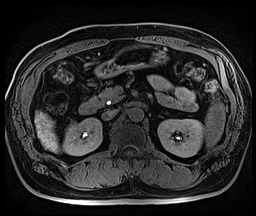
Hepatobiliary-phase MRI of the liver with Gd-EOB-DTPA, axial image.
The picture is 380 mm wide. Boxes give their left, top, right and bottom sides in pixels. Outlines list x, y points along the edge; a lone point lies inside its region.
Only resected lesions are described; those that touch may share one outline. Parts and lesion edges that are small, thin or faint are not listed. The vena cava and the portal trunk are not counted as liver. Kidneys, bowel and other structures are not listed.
{"liver": "outline (37, 113) (42, 113) (52, 122) (51, 130) (55, 136) (57, 144) (57, 149) (55, 151) (46, 148) (42, 143) (41, 139) (38, 136) (38, 130) (35, 123) (35, 117)", "spleen": "outline (217, 104) (220, 106) (223, 112) (222, 128) (221, 129) (221, 132) (215, 142) (212, 145) (208, 145) (207, 143) (208, 116) (212, 107)", "right paraspinal muscle group": "outline (102, 159) (109, 160) (117, 169) (119, 163) (127, 164) (128, 170) (121, 176) (118, 184) (110, 186) (101, 183) (95, 187) (82, 187) (70, 182) (69, 176) (73, 168) (87, 166)", "left paraspinal muscle group": "outline (150, 161) (161, 161) (172, 171) (174, 166) (183, 166) (189, 169) (192, 177) (186, 184) (176, 187) (147, 184) (136, 174) (133, 169) (133, 164) (140, 162) (144, 167)"}
This slice passes through no resected lesion.